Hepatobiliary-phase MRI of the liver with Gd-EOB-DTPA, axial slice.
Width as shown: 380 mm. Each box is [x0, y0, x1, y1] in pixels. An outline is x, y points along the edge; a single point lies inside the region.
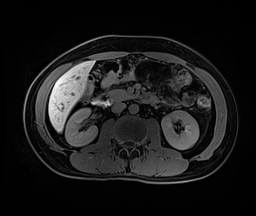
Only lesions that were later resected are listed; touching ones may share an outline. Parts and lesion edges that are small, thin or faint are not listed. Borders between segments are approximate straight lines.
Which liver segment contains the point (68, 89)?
Segment V.
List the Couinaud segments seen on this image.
Segments V and VI.
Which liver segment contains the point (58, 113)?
Segment VI.
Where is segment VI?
Outline 49,102 72,106 65,118 62,129 60,131 58,131 51,122 49,116.